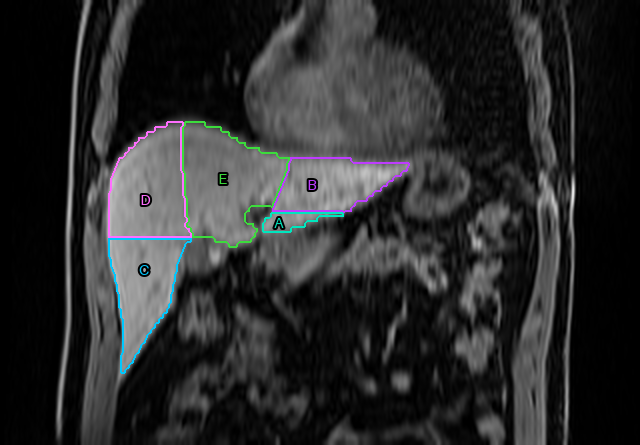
Gd-EOB-DTPA MRI, hepatobiliary phase, before liver resection, coronal reformat, with regions outlined and lettered.
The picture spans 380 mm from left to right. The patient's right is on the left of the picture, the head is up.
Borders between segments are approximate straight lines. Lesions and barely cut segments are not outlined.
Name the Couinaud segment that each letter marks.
A: segment 3
B: segment 2
C: segment 5
D: segment 8
E: segment 4